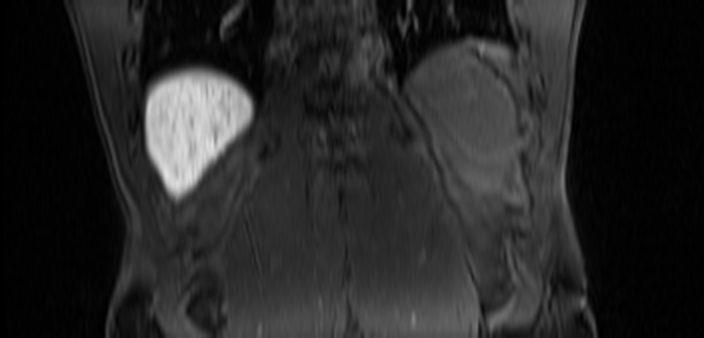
Gd-EOB-DTPA MRI, hepatobiliary phase, before liver resection, coronal reformat.
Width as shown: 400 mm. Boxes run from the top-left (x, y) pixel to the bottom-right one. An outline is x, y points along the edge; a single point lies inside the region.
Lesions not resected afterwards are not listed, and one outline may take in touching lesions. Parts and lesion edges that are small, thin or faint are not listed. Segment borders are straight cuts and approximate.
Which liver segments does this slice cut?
Segments VI and VII.
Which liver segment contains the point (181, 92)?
Segment VII.
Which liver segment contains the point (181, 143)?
Segment VI.
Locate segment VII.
Outline 171,74 224,74 239,85 251,110 146,110 154,85.
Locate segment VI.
Outline 146,111 251,111 251,114 241,130 209,159 195,183 183,194 172,194 148,151.